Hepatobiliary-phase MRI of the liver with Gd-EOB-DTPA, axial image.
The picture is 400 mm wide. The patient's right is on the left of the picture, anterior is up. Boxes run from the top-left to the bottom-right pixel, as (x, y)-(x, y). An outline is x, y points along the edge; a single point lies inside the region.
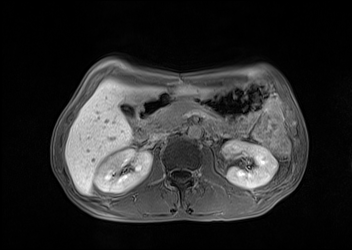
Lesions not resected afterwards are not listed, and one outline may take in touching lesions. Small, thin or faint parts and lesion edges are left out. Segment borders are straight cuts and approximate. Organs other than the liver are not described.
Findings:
- Couinaud segment III: (182, 91)
- Couinaud segment IV: outline (108, 79) (122, 84) (131, 85) (132, 87) (163, 87) (163, 88) (158, 95) (149, 98) (144, 102) (132, 103) (122, 100) (116, 90) (112, 87)
- Couinaud segment V: outline (106, 79) (109, 81) (111, 87) (115, 90) (121, 99) (117, 106) (119, 107) (131, 129) (130, 140) (124, 147) (119, 149) (67, 161) (65, 151) (70, 129) (84, 105) (94, 95) (100, 84)
- Couinaud segment VI: outline (111, 151) (112, 151) (104, 156) (94, 170) (91, 180) (91, 195) (81, 193) (74, 183) (67, 162)